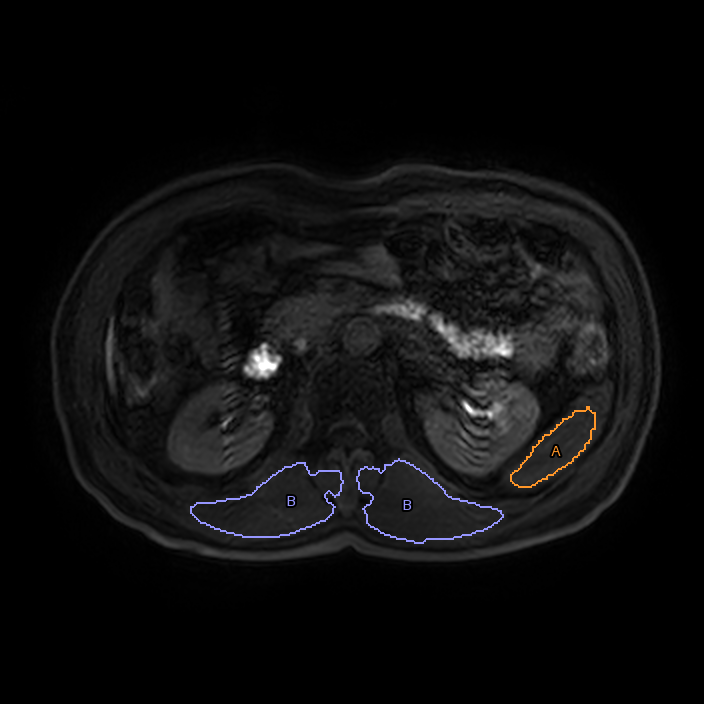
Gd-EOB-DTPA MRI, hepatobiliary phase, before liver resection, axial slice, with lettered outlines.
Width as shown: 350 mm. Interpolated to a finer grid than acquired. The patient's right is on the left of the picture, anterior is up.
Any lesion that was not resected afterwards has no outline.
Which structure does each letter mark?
A: spleen
B: back muscle group (paraspinal)